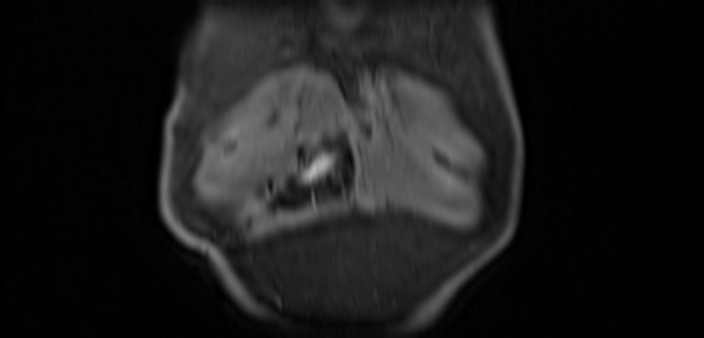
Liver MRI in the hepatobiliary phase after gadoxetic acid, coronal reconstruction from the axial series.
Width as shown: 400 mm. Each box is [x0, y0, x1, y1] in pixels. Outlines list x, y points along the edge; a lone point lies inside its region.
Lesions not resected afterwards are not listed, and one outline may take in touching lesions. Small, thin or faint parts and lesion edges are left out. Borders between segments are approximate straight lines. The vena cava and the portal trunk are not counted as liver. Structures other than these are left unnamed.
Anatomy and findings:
- Liver: outline 321,153 332,153 333,157 335,159 335,162 331,165 330,168 327,168 324,173 321,173 319,175 318,179 314,179 312,184 299,184 298,180 300,178 302,170 303,169 308,169 310,167 312,159 313,158 319,158